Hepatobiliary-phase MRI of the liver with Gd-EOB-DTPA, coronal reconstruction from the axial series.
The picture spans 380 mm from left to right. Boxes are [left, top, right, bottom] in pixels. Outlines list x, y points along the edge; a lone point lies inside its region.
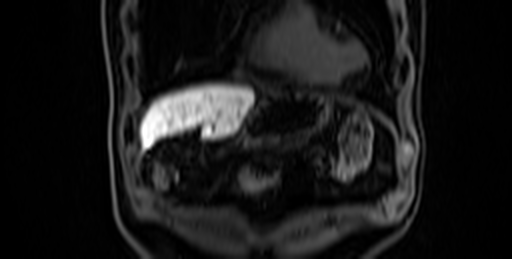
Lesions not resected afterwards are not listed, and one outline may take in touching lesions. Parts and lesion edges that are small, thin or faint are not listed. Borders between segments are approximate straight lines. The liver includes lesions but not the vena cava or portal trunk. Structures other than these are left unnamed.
{"liver": "outline 197,85 246,85 251,90 253,104 243,114 235,132 228,133 226,137 203,137 202,126 195,124 193,128 183,128 180,133 172,133 170,137 156,137 150,145 143,145 140,126 150,106 167,93 194,89"}
No lesion that was later resected is cut by this slice.